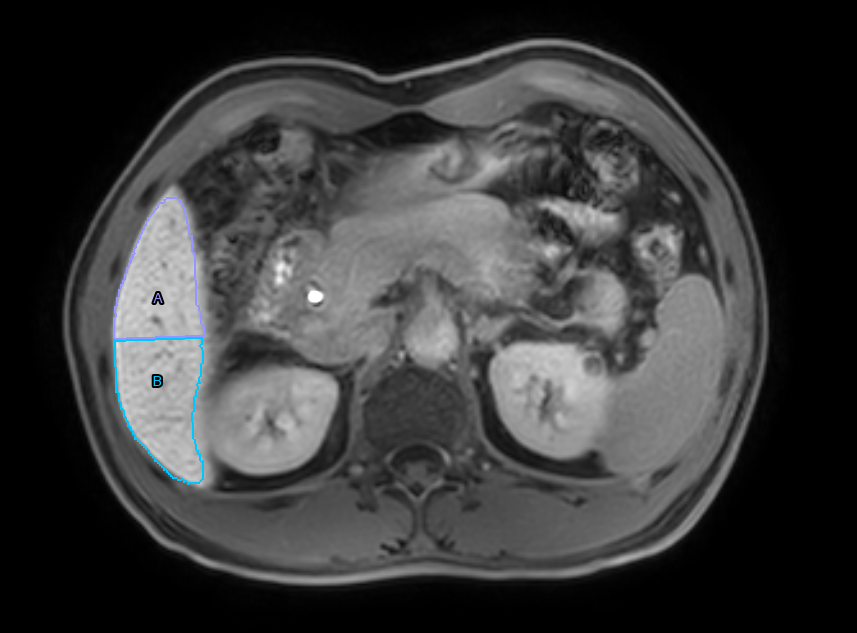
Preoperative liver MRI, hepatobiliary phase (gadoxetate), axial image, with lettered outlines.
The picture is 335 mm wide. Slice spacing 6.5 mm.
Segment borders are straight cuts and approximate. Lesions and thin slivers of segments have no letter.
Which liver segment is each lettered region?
A: segment V (right anterior section, inferior)
B: segment VI (right posterior section, inferior)